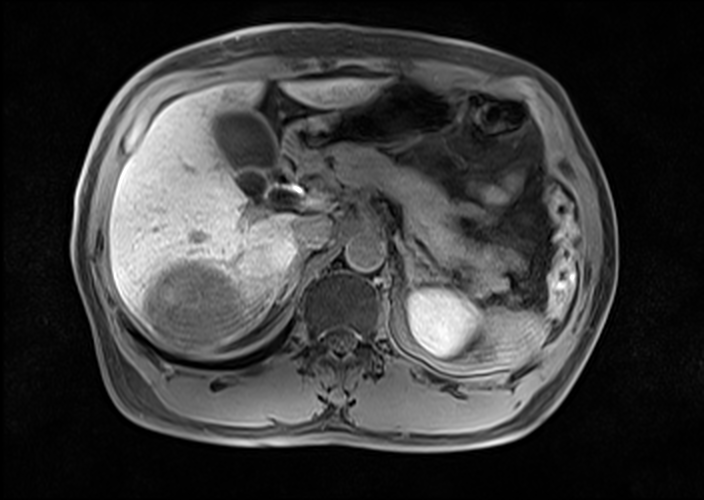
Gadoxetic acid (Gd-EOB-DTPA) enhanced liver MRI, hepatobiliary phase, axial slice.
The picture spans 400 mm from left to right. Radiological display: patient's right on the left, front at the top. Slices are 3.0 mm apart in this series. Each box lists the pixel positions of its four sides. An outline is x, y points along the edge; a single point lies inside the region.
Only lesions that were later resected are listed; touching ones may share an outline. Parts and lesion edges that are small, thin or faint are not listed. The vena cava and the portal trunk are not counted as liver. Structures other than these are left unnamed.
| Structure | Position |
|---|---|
| liver | left=110, top=82, right=297, bottom=351 and left=280, top=78, right=383, bottom=107 |
| spleen | left=488, top=314, right=541, bottom=363 |
| right paraspinal muscle group | left=168, top=362, right=331, bottom=419 |
| left paraspinal muscle group | left=342, top=368, right=507, bottom=427 |
| hepatic lesion | left=142, top=258, right=247, bottom=347; measuring 62 mm on this slice; hypointense to the surrounding liver |